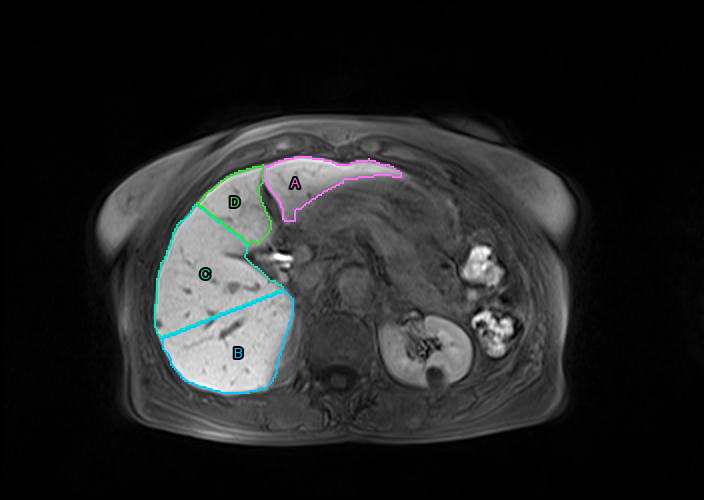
Preoperative liver MRI, hepatobiliary phase (gadoxetate), axial slice, with lettered outlines.
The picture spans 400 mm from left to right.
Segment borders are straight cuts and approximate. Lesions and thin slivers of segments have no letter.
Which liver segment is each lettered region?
A: segment III
B: segment VI
C: segment V
D: segment IV